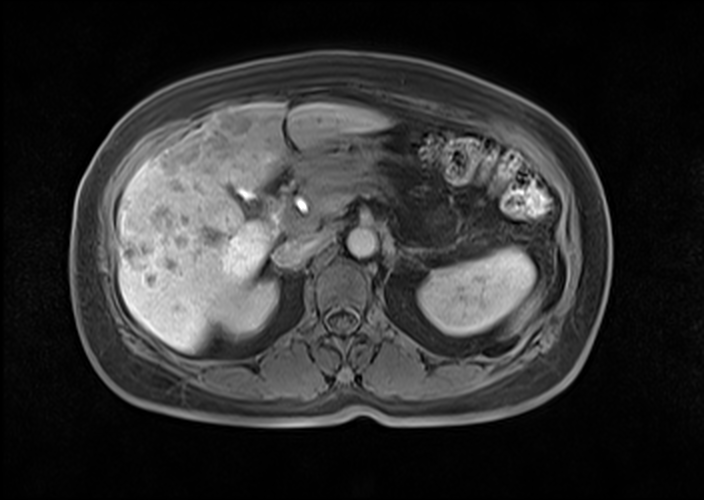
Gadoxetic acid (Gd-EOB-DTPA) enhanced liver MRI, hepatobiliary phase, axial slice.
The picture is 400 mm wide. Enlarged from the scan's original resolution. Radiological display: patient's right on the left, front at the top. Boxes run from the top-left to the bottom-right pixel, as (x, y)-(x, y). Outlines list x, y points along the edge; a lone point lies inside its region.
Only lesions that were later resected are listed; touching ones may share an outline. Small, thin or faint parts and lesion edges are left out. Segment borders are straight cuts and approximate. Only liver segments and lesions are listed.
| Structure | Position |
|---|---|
| segment III | outline (308, 102) (361, 106) (370, 112) (387, 114) (395, 121) (379, 131) (344, 135) (329, 145) (300, 149) (294, 145) (288, 129) (288, 112) |
| segment IV | outline (260, 100) (285, 102) (287, 109) (281, 118) (281, 131) (293, 159) (289, 167) (257, 191) (246, 191) (238, 187) (224, 169) (202, 128) (220, 112) |
| segment V | outline (200, 130) (229, 174) (227, 191) (239, 202) (245, 219) (263, 224) (271, 232) (271, 247) (263, 263) (251, 279) (120, 289) (118, 208) (132, 174) (150, 156) (157, 156) |
| segment VI | outline (240, 280) (251, 281) (217, 320) (199, 353) (184, 353) (162, 341) (132, 315) (122, 297) (122, 290) |
| focal liver lesion 1 | outline (156, 204) (171, 204) (187, 212) (189, 221) (179, 232) (187, 243) (180, 247) (174, 235) (161, 246) (155, 265) (130, 263) (122, 255) (126, 220) (132, 214) (147, 214) and outline (148, 274) (151, 274) (155, 278) (155, 281) (151, 285) (148, 285) (144, 281) (144, 278) and outline (238, 110) (257, 114) (257, 125) (239, 155) (214, 153) (187, 167) (178, 163) (175, 173) (162, 169) (160, 156) and outline (168, 258) (171, 258) (175, 262) (175, 265) (171, 269) (168, 269) (164, 265) (164, 262); lying in segments IV and V; longest diameter 63 mm here (largest piece) |
| focal liver lesion 2 | outline (126, 198) (131, 198) (133, 200) (133, 203) (131, 204) (131, 207) (129, 209) (126, 209) (124, 207) (124, 200); in segment V; longest diameter 7 mm here |